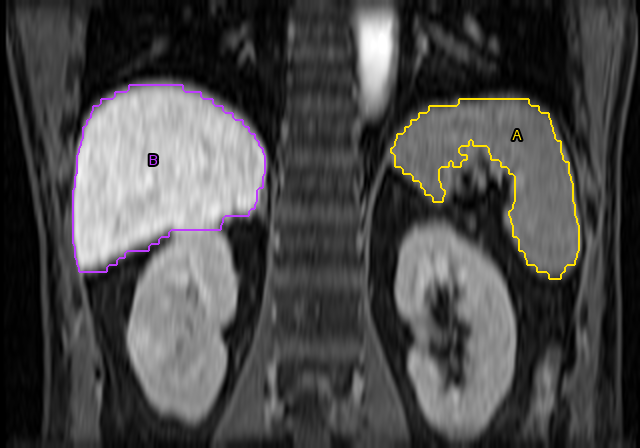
Preoperative liver MRI, hepatobiliary phase (gadoxetate), coronal reconstruction from the axial series, with lettered outlines.
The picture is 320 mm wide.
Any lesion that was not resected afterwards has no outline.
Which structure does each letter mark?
A: spleen
B: liver